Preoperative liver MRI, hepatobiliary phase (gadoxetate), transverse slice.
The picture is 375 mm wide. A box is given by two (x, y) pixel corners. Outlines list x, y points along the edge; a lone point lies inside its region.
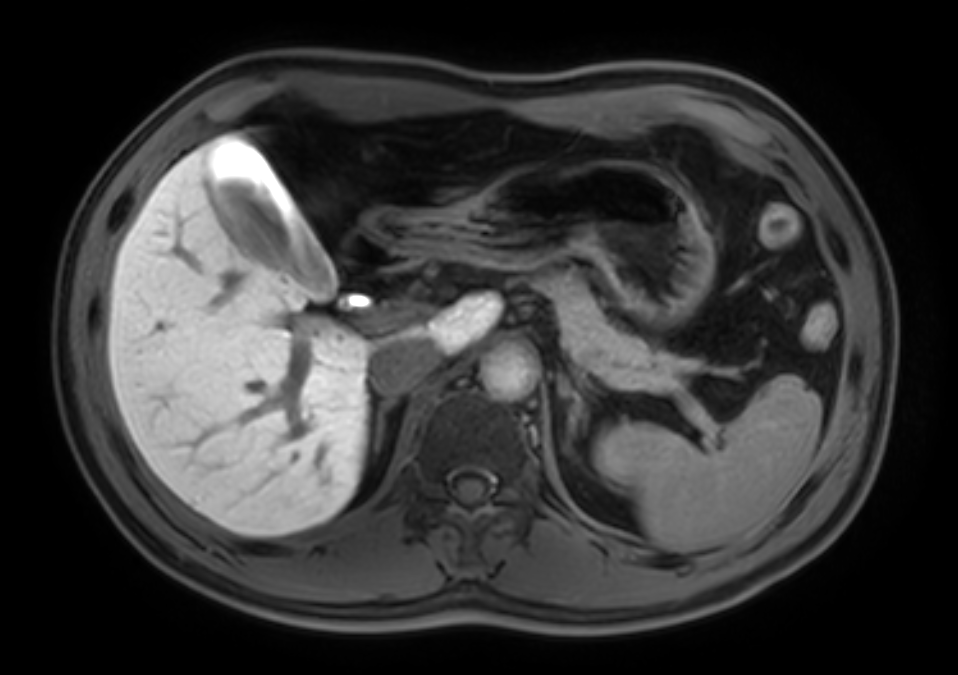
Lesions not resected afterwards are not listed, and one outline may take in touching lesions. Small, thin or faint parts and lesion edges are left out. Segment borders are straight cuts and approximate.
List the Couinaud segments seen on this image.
S1, S5 and S6.
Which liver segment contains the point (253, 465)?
S6.
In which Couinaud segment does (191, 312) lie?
S5.